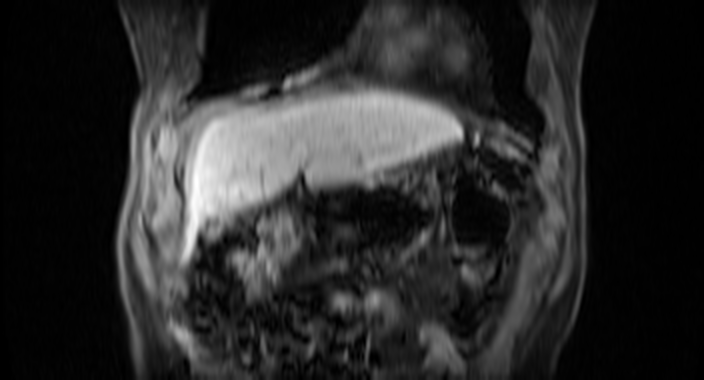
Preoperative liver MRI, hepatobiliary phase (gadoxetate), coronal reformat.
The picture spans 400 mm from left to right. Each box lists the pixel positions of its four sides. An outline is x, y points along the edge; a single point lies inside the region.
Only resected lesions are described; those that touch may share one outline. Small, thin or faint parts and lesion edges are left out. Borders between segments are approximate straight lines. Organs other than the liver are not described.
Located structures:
- Segment II (left lateral section, superior): outline (396, 90) (401, 95) (434, 100) (437, 106) (450, 111) (461, 128) (455, 141) (338, 141) (339, 137) (348, 137) (361, 127) (370, 127) (373, 121) (394, 116)
- Segment III (left lateral section, inferior): outline (321, 142) (443, 143) (443, 146) (421, 152) (418, 157) (407, 157) (404, 163) (394, 163) (392, 168) (379, 168) (369, 178) (345, 178) (342, 184) (309, 184) (306, 169) (312, 162) (312, 149) (318, 148)
- Segment IV (left medial section): outline (359, 90) (395, 90) (395, 114) (373, 120) (370, 126) (361, 126) (337, 141) (321, 141) (311, 149) (307, 167) (299, 168) (290, 184) (266, 200) (204, 215) (200, 143) (208, 122) (224, 106) (282, 106) (285, 100) (356, 95)
- Segment V (right anterior section, inferior): outline (197, 153) (203, 159) (203, 215) (199, 215) (197, 220) (193, 221) (190, 209) (190, 191) (192, 188) (194, 159)